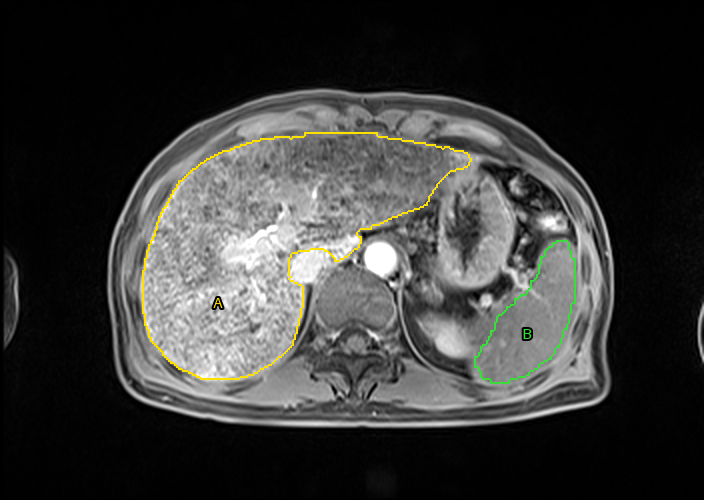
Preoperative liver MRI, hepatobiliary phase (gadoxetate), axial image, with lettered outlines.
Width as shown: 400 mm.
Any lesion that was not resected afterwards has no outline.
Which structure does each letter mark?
A: liver
B: spleen